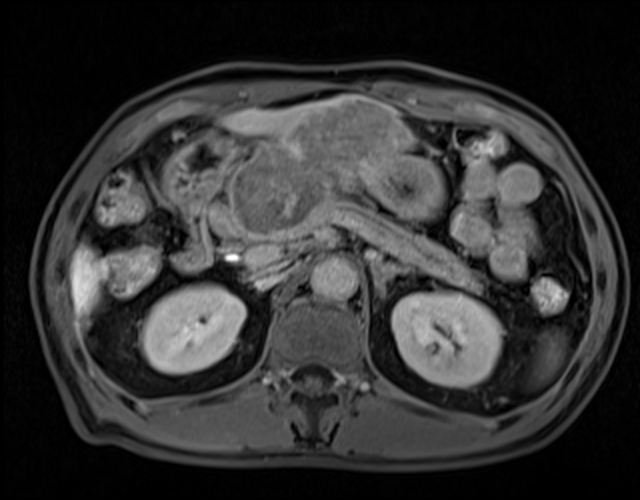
Hepatobiliary-phase MRI of the liver with Gd-EOB-DTPA, axial image.
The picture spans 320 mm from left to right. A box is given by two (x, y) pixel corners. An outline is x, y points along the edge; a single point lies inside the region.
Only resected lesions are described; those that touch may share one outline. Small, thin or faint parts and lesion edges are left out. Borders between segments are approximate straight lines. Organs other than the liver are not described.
{"Couinaud segment III": "(218, 94)-(417, 237)", "Couinaud segment V": "(70, 246)-(99, 299)", "focal liver lesion": "(232, 98)-(411, 233); lying in Couinaud segment III; 97 mm across on this slice; hypointense relative to the liver"}